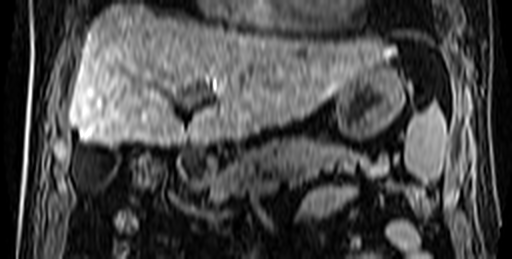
Hepatobiliary-phase MRI of the liver with Gd-EOB-DTPA, coronal reconstruction from the axial series.
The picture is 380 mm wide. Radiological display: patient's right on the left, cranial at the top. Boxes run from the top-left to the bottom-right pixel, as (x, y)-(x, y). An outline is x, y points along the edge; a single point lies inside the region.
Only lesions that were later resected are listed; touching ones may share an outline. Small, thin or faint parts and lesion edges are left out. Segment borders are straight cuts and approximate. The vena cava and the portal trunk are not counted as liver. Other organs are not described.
Anatomy and findings:
- Liver: (70, 4)-(393, 145)
- Spleen: (406, 109)-(443, 181)
- Lesion: (298, 45)-(307, 60); in Couinaud segment II; 11 mm across on this slice; hypointense relative to the liver